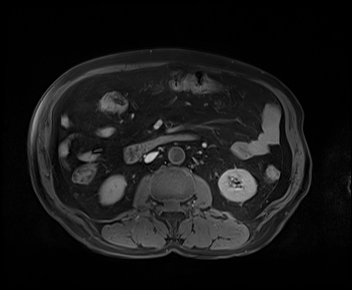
Hepatobiliary-phase MRI of the liver with Gd-EOB-DTPA, transverse slice.
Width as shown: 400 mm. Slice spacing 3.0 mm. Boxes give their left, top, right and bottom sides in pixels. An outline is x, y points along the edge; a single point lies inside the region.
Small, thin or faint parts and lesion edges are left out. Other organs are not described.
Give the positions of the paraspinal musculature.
The right paraspinal musculature occupies left=103, top=212, right=168, bottom=248. The left paraspinal musculature lies at left=180, top=209, right=249, bottom=248.